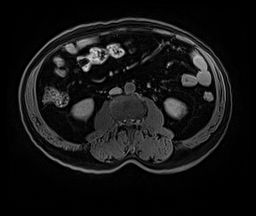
Liver MRI in the hepatobiliary phase after gadoxetic acid, transverse slice.
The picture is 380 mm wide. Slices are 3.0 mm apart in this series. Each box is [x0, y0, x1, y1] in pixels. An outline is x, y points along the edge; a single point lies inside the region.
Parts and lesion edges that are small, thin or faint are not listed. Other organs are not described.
Located structures:
- Right paraspinal muscle group (erector spinae): outline 122,131 126,134 126,140 122,143 123,156 117,159 111,155 100,161 91,152 94,145 106,137 109,141 114,136 116,142
- Left paraspinal muscle group (erector spinae): outline 137,130 143,135 144,140 147,135 153,136 157,140 164,137 169,139 172,145 170,155 161,162 155,161 153,154 148,159 141,158 142,150 134,142